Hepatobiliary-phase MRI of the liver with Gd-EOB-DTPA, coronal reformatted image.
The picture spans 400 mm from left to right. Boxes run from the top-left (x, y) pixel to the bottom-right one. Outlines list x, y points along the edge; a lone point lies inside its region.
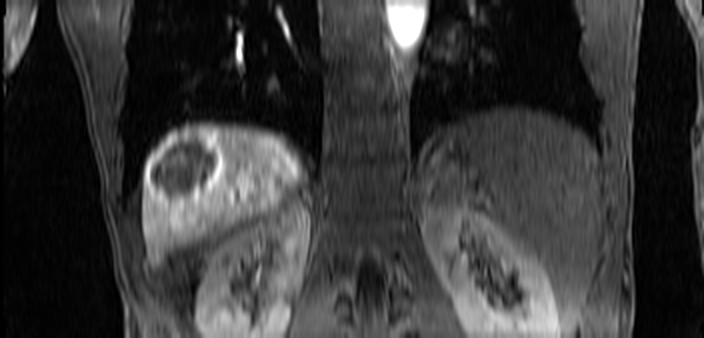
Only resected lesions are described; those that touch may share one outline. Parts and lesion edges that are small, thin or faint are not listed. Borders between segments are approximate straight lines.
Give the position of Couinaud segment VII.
(142, 127) to (309, 184).
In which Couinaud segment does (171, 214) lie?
Couinaud segment VI.
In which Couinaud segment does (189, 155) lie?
Couinaud segment VII.
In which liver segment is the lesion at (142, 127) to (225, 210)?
Couinaud segment VII with extension into Couinaud segment VI.
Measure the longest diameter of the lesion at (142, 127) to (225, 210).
About 58 mm.
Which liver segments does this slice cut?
Couinaud segments VI and VII.
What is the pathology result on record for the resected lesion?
Hepatocellular carcinoma.